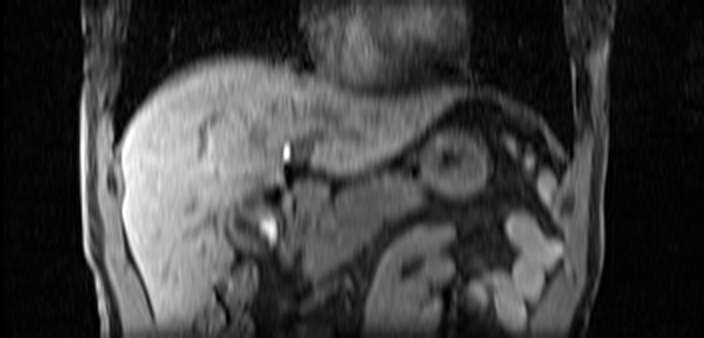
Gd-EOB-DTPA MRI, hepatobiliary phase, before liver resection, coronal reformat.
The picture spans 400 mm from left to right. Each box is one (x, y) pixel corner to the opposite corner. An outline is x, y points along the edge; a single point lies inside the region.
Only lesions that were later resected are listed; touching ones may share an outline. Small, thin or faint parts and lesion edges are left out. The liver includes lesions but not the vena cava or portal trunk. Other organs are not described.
Anatomy and findings:
- Liver: outline 215,53 294,58 275,67 290,69 299,79 330,79 333,90 347,95 451,98 396,152 352,173 315,168 316,138 297,136 275,178 256,179 231,202 223,236 233,257 211,286 203,315 191,318 187,337 162,337 122,215 124,138 136,112 160,85 190,69 197,58
This slice passes through no resected lesion.